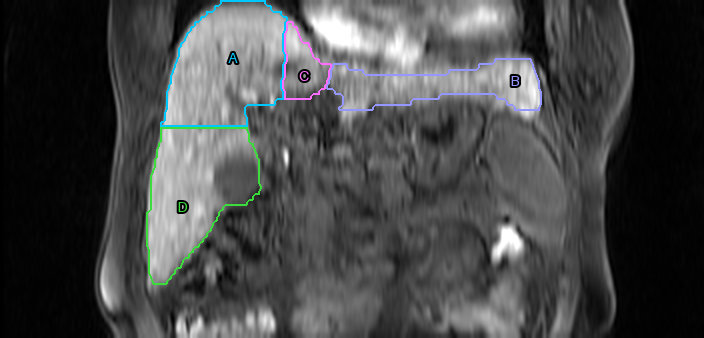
Hepatobiliary-phase MRI of the liver with Gd-EOB-DTPA, coronal reconstruction from the axial series, with lettered outlines.
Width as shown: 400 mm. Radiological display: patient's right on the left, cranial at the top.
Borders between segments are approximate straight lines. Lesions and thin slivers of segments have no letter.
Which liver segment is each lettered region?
A: segment VIII
B: segment II
C: segment IV
D: segment V